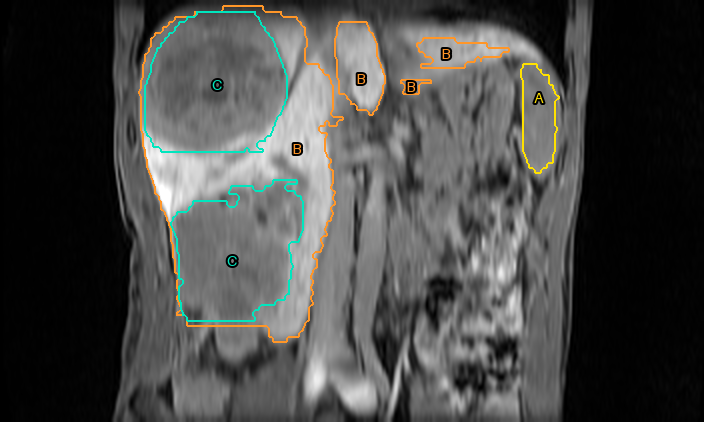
Gadoxetic acid (Gd-EOB-DTPA) enhanced liver MRI, hepatobiliary phase, coronal reformat, with lettered outlines.
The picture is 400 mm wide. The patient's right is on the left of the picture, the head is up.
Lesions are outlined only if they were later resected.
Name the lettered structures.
A: spleen
B: liver
C: hepatic lesion (later resected)